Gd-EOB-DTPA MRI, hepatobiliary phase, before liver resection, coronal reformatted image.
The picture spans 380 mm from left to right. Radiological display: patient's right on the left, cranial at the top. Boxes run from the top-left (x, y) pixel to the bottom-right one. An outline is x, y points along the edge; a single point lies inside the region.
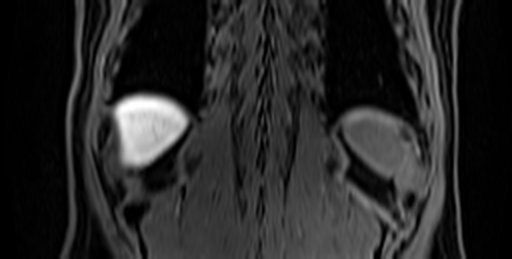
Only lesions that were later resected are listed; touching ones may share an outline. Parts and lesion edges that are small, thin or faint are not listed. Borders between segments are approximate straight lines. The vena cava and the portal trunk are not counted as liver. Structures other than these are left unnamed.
The liver is seen at outline 129,97 162,97 176,105 185,118 179,136 156,157 142,165 131,165 122,156 122,134 116,110. The spleen lies at outline 359,109 382,109 377,116 388,121 399,134 399,140 403,142 401,148 415,163 409,167 413,172 404,185 388,173 379,173 350,144 346,132 348,122.
This slice passes through no resected lesion.